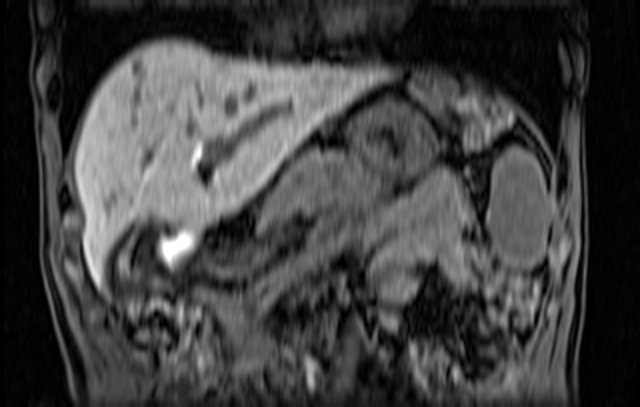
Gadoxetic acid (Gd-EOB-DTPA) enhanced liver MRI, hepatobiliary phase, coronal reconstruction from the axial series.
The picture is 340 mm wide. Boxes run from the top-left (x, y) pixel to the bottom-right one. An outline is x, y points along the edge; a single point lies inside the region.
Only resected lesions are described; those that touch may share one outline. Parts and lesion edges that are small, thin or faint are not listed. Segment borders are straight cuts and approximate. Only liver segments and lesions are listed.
Segment II is seen at (280, 106). Segment III lies at (237, 180). Segment IV is seen at (203, 112). Segment V lies at (112, 198). Segment VIII lies at (123, 129).
No lesion that was later resected is cut by this slice.